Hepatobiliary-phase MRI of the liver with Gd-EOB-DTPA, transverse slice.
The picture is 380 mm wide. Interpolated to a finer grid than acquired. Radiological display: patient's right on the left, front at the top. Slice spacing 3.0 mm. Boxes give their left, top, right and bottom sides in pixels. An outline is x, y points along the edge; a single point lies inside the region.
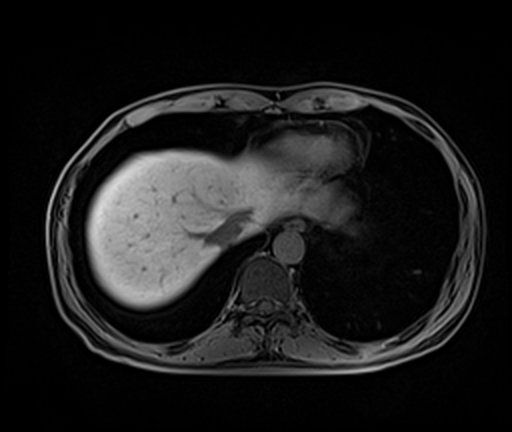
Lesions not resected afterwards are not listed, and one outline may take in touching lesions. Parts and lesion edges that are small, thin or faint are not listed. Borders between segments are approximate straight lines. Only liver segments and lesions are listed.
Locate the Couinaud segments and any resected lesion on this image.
S1 occupies outline (250, 220) (251, 220) (252, 222) (255, 222) (256, 224) (259, 224) (261, 227) (260, 227) (259, 229) (255, 232) (255, 233) (252, 233) (251, 235) (246, 235) (245, 237) (242, 237) (242, 224) (243, 224) (244, 222) (249, 222). S2 occupies outline (210, 156) (224, 162) (237, 162) (242, 158) (255, 158) (267, 162) (285, 174) (289, 183) (300, 192) (325, 194) (325, 211) (314, 215) (294, 209) (276, 215) (260, 225) (250, 219) (247, 211) (234, 211) (218, 176) (214, 173). S4 lies at outline (170, 150) (199, 152) (209, 156) (213, 173) (233, 208) (231, 215) (220, 221) (110, 181) (116, 172) (134, 158). S7: outline (206, 242) (219, 250) (217, 255) (179, 293) (165, 301) (153, 305) (132, 305) (118, 299) (102, 281) (181, 254). S8 is seen at outline (108, 182) (121, 184) (142, 194) (219, 220) (221, 223) (207, 234) (205, 243) (197, 247) (107, 279) (100, 279) (90, 253) (88, 224) (94, 202).
No lesion that was later resected is cut by this slice.